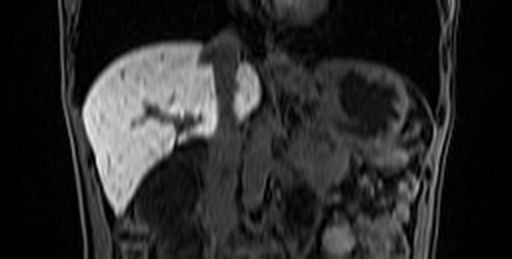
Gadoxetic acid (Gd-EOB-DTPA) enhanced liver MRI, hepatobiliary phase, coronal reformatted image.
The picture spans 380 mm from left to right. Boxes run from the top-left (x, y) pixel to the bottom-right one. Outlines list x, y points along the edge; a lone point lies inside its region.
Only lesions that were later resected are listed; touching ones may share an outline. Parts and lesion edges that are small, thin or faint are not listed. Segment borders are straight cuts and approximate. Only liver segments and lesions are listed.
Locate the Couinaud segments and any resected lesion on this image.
Segment I (caudate lobe) is seen at outline 240,65 253,65 259,78 257,83 261,86 257,90 261,95 255,98 257,108 251,110 251,116 243,118 243,124 238,124 232,112 232,102 238,95 236,90. Segment V (right anterior section, inferior) lies at outline 84,113 184,113 183,120 175,124 187,130 200,124 197,113 216,113 217,120 212,137 197,133 172,137 169,152 153,159 123,213 114,213 104,193. Segment VIII (right anterior section, superior): outline 155,40 202,40 207,45 211,55 217,57 213,65 215,112 84,112 88,94 102,69 106,69 110,61 126,53 128,49 136,49 138,45 152,45.
No resected lesion lies on this slice.